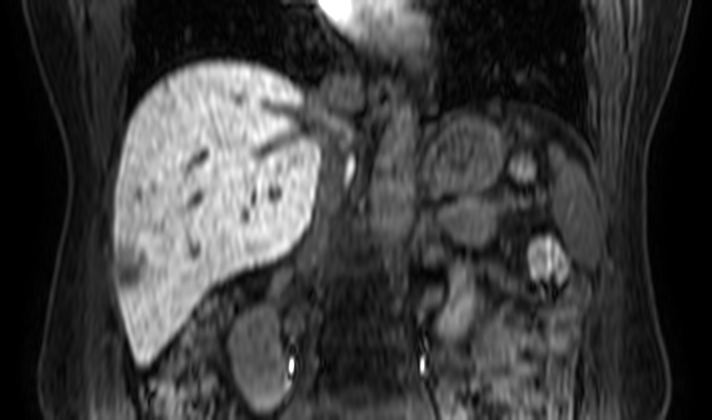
Gd-EOB-DTPA MRI, hepatobiliary phase, before liver resection, coronal reformatted image.
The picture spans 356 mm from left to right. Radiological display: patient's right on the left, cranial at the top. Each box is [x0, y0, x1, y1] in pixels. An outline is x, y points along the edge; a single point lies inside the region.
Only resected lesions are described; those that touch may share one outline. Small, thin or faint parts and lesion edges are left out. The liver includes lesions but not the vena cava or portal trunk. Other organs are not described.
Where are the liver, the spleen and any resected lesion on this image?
The liver lies at outline 203,60 242,60 284,80 301,101 297,118 303,134 314,140 319,149 319,174 309,218 291,246 282,255 239,267 211,283 149,362 139,363 116,286 114,201 120,161 138,105 163,80. The spleen is seen at outline 551,144 565,153 561,157 563,160 574,160 581,165 591,194 595,197 601,242 597,245 594,263 579,263 568,250 556,226 556,161 552,158. The lesion is seen at outline 121,252 130,252 129,258 137,265 141,272 145,273 141,277 141,282 130,291 125,291 116,278 118,274 116,270 118,266 116,257, measuring 20 mm on this slice, hypointense to the surrounding liver.